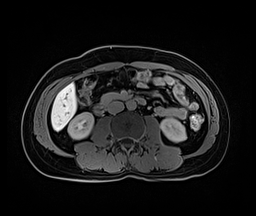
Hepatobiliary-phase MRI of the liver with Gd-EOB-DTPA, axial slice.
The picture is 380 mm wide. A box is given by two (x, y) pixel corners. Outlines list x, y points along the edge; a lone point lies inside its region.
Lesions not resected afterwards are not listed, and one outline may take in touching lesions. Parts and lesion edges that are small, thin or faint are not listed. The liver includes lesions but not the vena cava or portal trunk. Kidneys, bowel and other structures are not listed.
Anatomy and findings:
- Liver: (51, 84)-(75, 130)
- Right back muscle group (paraspinal): (76, 150)-(126, 172)
- Left back muscle group (paraspinal): (128, 151)-(182, 172)
This slice passes through no resected lesion.